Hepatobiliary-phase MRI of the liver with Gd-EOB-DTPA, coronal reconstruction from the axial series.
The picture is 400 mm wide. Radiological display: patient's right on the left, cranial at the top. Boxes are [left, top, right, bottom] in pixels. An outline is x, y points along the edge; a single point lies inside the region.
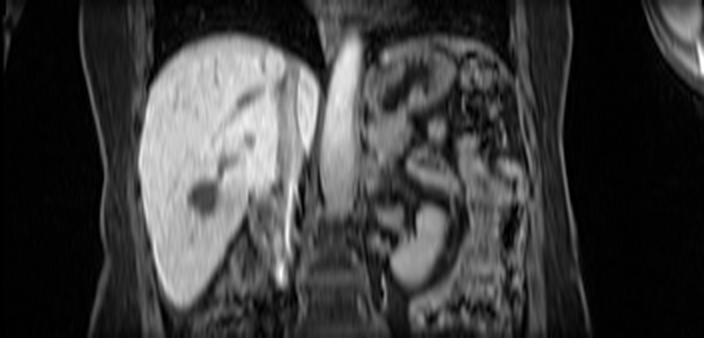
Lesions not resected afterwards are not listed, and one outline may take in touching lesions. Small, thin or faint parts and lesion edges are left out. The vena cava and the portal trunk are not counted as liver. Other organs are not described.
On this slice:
- Liver: outline 199,37 262,37 271,48 279,48 287,67 275,80 275,88 285,93 277,96 277,183 247,196 239,230 227,244 213,278 186,311 177,311 166,299 158,278 146,225 138,167 140,138 150,85 178,48 186,48 and outline 301,69 308,69 315,75 319,91 315,130 310,147 302,146 298,130 298,80
This slice passes through no resected lesion.